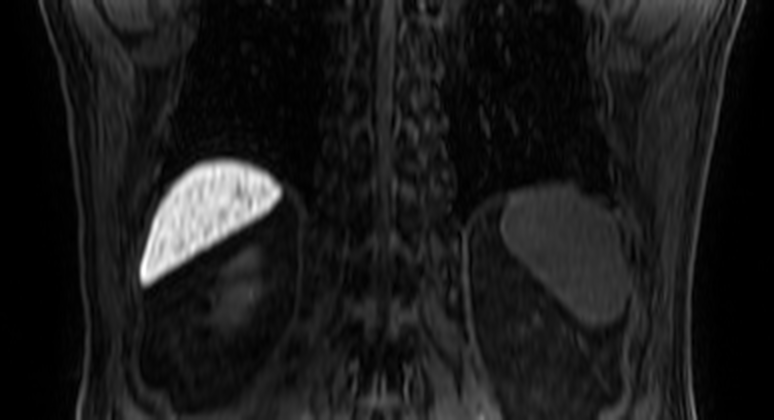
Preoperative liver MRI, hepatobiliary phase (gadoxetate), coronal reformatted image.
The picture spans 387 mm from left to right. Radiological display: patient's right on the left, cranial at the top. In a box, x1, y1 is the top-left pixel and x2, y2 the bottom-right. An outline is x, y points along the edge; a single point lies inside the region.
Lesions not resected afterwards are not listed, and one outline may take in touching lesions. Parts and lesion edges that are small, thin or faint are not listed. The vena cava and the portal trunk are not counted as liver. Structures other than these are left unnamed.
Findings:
- Liver: outline 221,160 248,164 270,176 277,185 271,202 174,267 165,267 152,279 139,283 136,273 140,253 162,201 168,200 191,172
- Spleen: outline 543,188 568,188 607,217 625,273 621,301 625,310 614,323 585,323 579,319 562,299 555,299 530,274 528,265 508,246 502,234 506,205 519,192 540,192
No lesion that was later resected is cut by this slice.